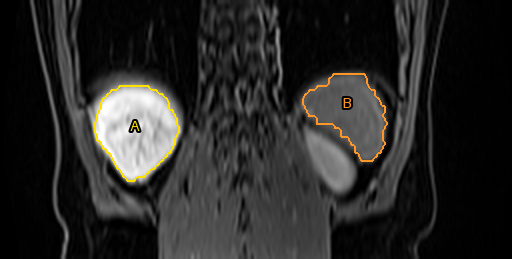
Preoperative liver MRI, hepatobiliary phase (gadoxetate), coronal reconstruction from the axial series, with regions outlined and lettered.
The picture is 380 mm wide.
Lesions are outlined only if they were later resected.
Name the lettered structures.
A: liver
B: spleen